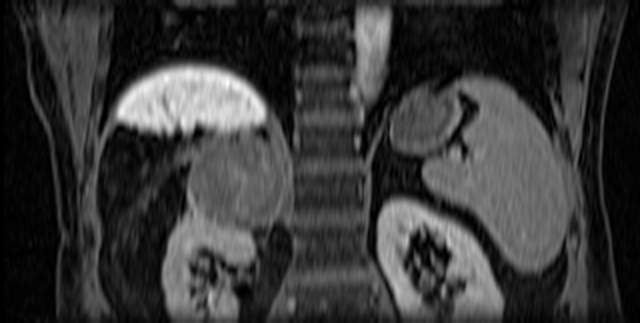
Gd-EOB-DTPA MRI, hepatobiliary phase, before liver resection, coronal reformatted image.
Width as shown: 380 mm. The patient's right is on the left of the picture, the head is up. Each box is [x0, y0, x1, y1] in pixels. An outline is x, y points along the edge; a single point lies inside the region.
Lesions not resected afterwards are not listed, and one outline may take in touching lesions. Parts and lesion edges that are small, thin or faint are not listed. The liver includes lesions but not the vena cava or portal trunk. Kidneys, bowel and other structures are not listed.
{"liver": "[118, 66, 287, 231]", "spleen": "outline 479,86 508,86 517,101 525,102 543,127 549,155 559,167 565,220 553,261 538,272 523,272 474,206 441,196 424,175 428,162 468,160 468,132 480,114 478,97 470,92", "focal liver lesion": "[186, 121, 287, 231]; 72 mm across on this slice; hypointense to the surrounding liver"}